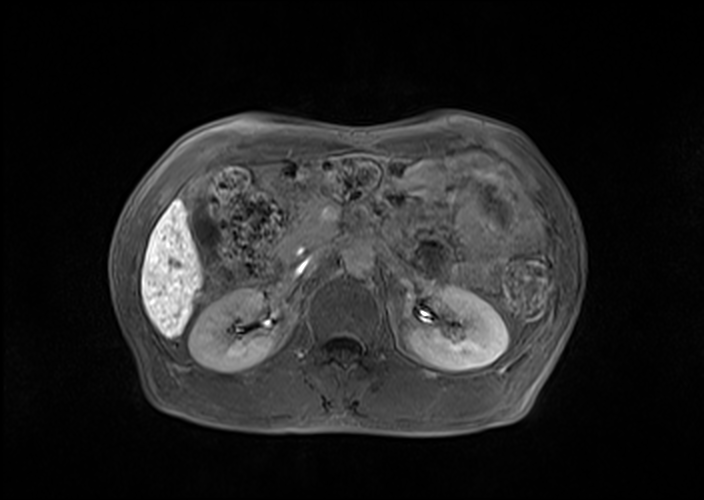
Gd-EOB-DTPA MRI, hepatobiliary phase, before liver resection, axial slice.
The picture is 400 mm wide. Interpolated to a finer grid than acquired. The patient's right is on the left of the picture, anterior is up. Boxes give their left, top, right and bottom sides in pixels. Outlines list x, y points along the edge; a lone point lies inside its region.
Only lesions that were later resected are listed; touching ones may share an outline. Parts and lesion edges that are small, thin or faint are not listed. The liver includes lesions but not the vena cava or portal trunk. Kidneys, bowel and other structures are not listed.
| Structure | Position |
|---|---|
| liver | left=142, top=200, right=203, bottom=337 |
| right paraspinal musculature | (285, 393) |
| left paraspinal musculature | (402, 398) |